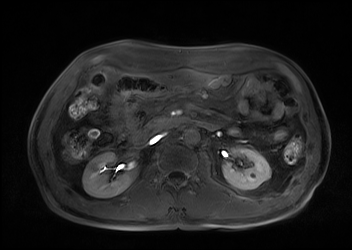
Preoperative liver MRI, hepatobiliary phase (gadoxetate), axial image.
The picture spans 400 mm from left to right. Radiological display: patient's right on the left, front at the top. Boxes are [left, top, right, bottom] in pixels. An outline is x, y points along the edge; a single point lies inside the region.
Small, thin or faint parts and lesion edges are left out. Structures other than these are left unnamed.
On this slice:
- Right paraspinal musculature: outline 148,186 152,187 157,192 167,192 171,196 171,205 167,209 166,213 160,217 135,219 120,218 98,214 89,208 93,205 125,205 129,202 132,195
- Left paraspinal musculature: outline 203,186 222,192 231,198 255,203 258,205 258,208 253,212 228,218 190,216 185,212 185,209 180,202 180,196 188,191 196,193